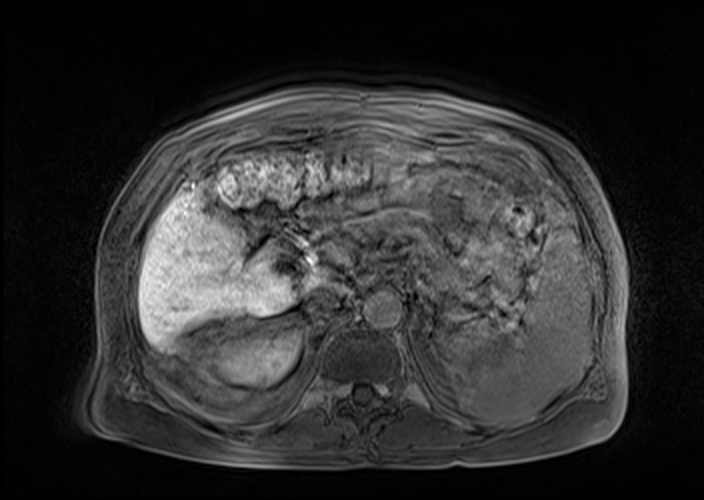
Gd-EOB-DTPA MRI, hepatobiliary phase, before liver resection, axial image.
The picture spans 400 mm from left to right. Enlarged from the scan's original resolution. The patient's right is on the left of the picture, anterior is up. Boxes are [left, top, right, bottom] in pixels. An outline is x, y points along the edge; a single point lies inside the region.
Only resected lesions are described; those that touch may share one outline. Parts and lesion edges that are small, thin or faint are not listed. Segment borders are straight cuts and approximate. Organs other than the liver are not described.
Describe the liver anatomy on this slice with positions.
Segment 5 occupies outline 186,190 197,192 201,207 210,216 241,228 250,254 257,254 260,248 269,244 275,250 277,265 295,282 295,295 142,297 140,272 146,246 166,206. Segment 6 is seen at outline 140,296 295,296 297,303 267,317 222,315 206,319 183,334 173,353 166,353 160,351 142,329 138,313.
This slice passes through no resected lesion.